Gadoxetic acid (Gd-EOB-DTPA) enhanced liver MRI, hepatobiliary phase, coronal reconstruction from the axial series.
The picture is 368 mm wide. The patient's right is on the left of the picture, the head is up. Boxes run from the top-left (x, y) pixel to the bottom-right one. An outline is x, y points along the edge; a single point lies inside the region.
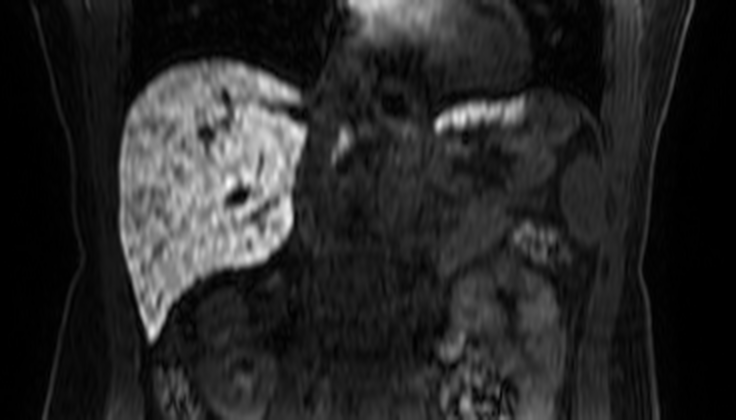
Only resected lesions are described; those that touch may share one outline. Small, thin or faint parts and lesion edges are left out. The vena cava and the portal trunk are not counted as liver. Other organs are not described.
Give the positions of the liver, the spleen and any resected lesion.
The liver is seen at outline 203,56 240,60 284,80 300,92 305,97 301,109 307,125 305,158 289,197 291,222 285,233 287,238 282,236 260,259 211,267 202,275 195,275 179,289 175,302 163,313 167,322 157,329 159,334 150,342 118,234 124,125 145,84 156,80 159,72 and outline 531,92 558,92 587,105 587,114 579,115 575,121 581,130 575,131 568,143 533,143 534,121 521,112 500,119 479,119 470,127 434,130 438,126 437,116 469,100 526,96 523,102 527,107. Spleen: outline 579,156 597,165 603,189 605,222 590,247 576,238 562,210 562,177. Liver lesion: outline 531,92 558,92 561,96 580,100 587,105 587,114 579,115 575,121 581,130 575,131 568,143 532,142 536,134 532,126 534,121 522,114 530,102, longest diameter 33 mm here, darker than the surrounding parenchyma.